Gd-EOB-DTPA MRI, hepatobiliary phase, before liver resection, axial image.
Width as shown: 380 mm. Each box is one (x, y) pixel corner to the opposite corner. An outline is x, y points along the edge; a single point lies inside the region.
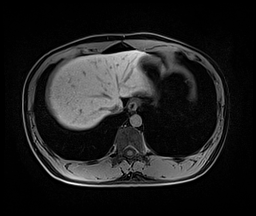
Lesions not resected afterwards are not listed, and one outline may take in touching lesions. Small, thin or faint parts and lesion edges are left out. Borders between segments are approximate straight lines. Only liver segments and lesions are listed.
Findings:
- Segment 1: (115, 98) to (122, 106)
- Segment 2: outline 132,50 143,52 145,54 139,59 138,65 149,84 150,91 136,91 130,95 120,97 111,54
- Segment 4: outline 97,54 110,54 111,56 119,97 114,101 90,83 73,74 64,66 69,61 76,58
- Segment 7: (54, 109) to (109, 128)
- Segment 8: outline 62,66 73,75 96,88 107,97 111,99 114,102 114,104 109,108 53,110 49,99 50,87 55,73
No lesion that was later resected is cut by this slice.